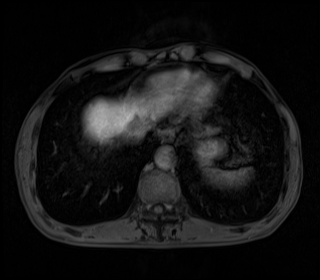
Preoperative liver MRI, hepatobiliary phase (gadoxetate): 9 axial slices through the liver, ordered from head to feet.
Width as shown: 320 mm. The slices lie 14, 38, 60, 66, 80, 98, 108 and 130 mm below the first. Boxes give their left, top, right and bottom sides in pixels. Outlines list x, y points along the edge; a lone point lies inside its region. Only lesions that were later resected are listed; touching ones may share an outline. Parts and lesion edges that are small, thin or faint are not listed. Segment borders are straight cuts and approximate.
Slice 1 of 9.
Seen here: S2, S4 and S8.
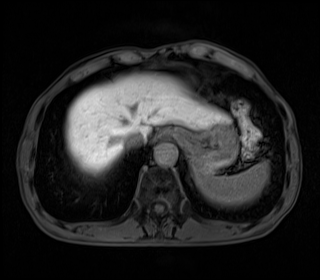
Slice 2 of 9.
Seen here: S1, S2, S4, S7 and S8.
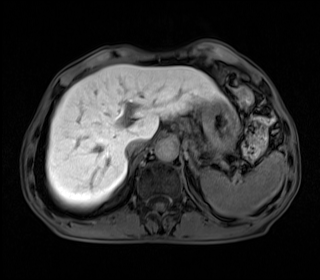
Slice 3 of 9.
Seen here: S1, S3, S4, S7 and S8.
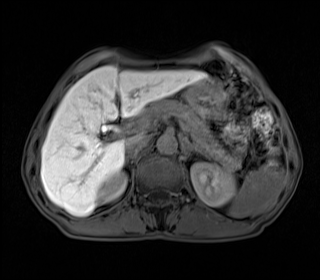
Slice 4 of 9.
Seen here: S3, S4, S5 and S6.
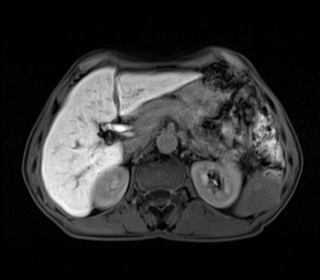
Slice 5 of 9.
Seen here: S3, S4, S5 and S6.
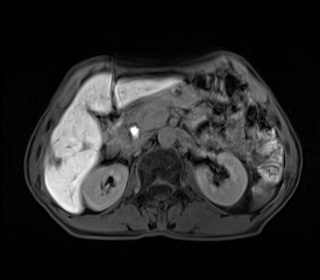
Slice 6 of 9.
Seen here: S3, S4, S5 and S6. Lesion at left=44, top=145, right=61, bottom=170, in S6, longest diameter 27 mm here, hypointense relative to the liver.
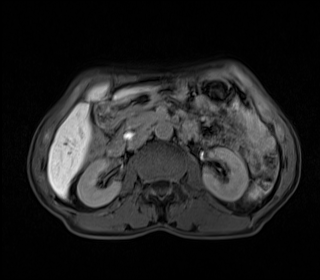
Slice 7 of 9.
Seen here: S3, S4, S5 and S6.
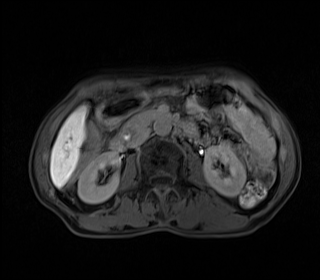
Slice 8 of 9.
Seen here: the liver.
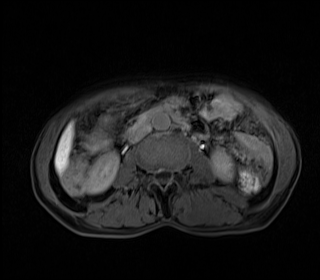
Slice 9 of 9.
Seen here: the liver.
Impression: lesion in S6, up to 29 mm across; later resected. Pathology result on record: hepatocellular carcinoma. Pathology of the surrounding liver: fibrosis or cirrhosis.